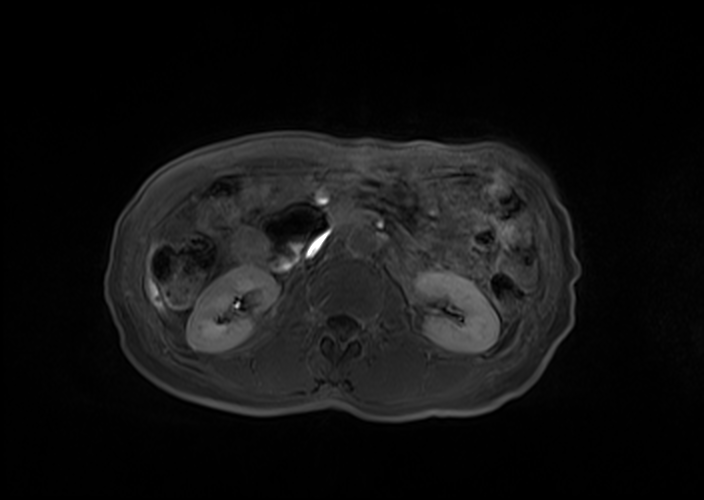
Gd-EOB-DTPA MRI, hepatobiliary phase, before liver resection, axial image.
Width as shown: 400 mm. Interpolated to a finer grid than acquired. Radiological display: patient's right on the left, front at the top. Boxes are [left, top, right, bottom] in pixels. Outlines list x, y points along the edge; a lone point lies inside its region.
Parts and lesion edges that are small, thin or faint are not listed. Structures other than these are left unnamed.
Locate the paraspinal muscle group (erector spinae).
The right paraspinal muscle group (erector spinae) is seen at (284, 367). The left paraspinal muscle group (erector spinae) lies at (390, 375).